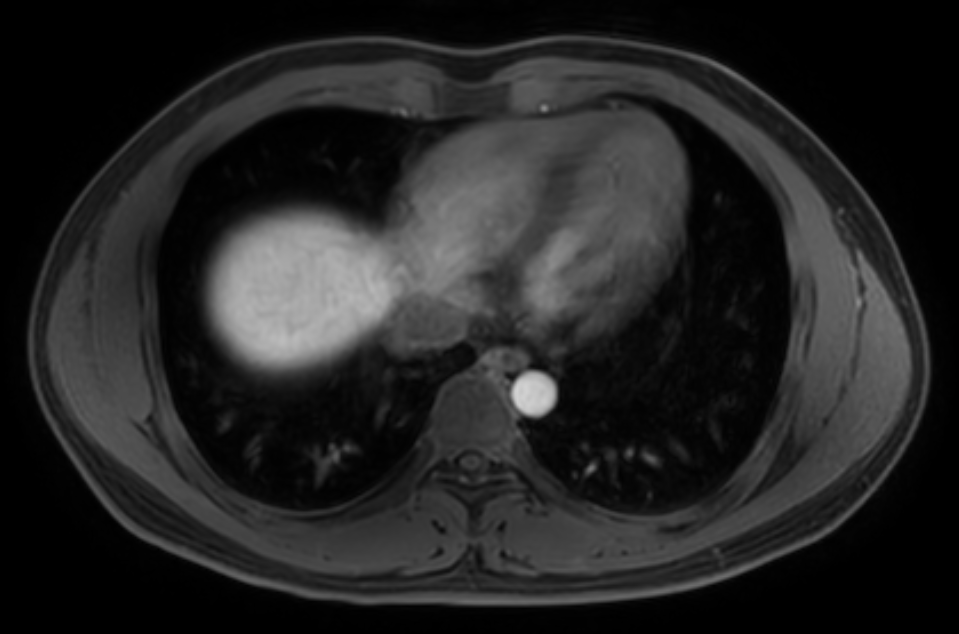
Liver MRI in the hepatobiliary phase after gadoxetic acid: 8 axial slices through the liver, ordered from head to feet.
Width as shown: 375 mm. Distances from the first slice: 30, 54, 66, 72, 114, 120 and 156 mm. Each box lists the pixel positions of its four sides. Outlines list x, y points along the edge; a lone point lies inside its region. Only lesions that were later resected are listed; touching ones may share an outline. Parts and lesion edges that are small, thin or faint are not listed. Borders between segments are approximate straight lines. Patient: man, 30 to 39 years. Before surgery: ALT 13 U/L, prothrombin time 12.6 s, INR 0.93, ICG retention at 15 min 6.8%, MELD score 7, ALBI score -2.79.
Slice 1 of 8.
Seen here: segments 4 and 8.
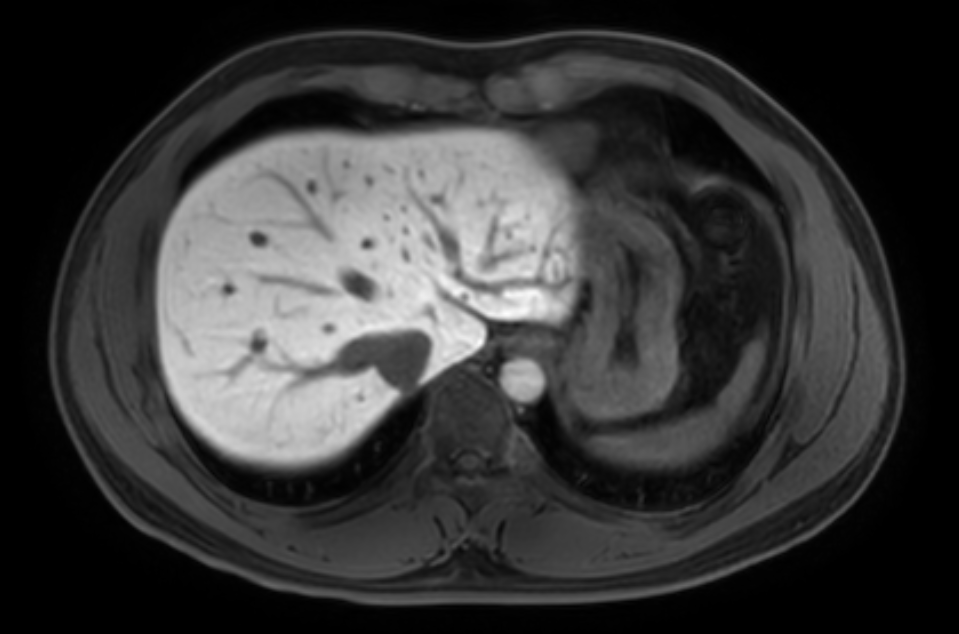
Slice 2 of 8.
Seen here: segments 1, 2, 4, 7 and 8.
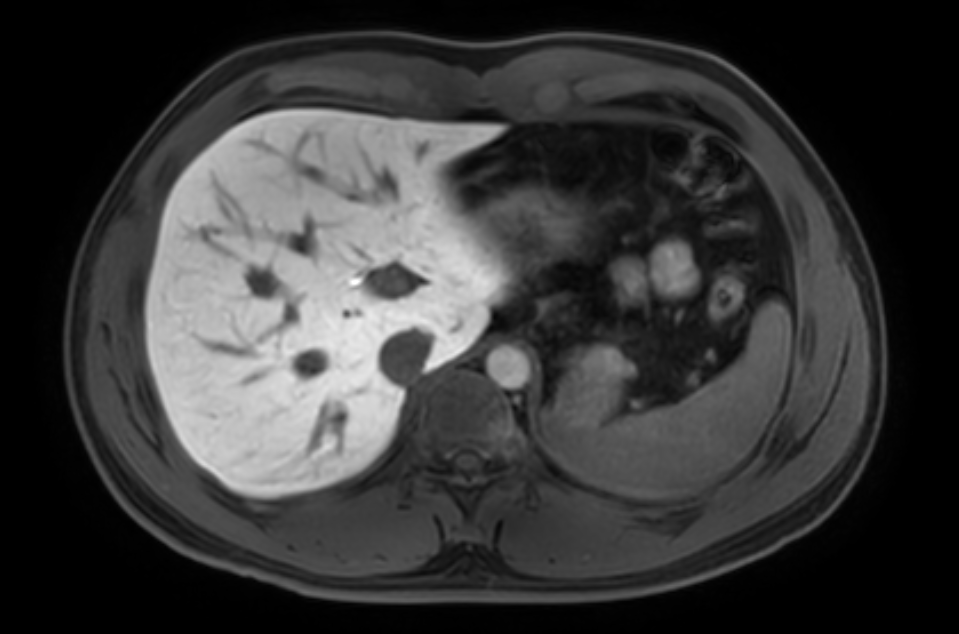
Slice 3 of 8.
Seen here: segments 1, 3, 4, 7 and 8.
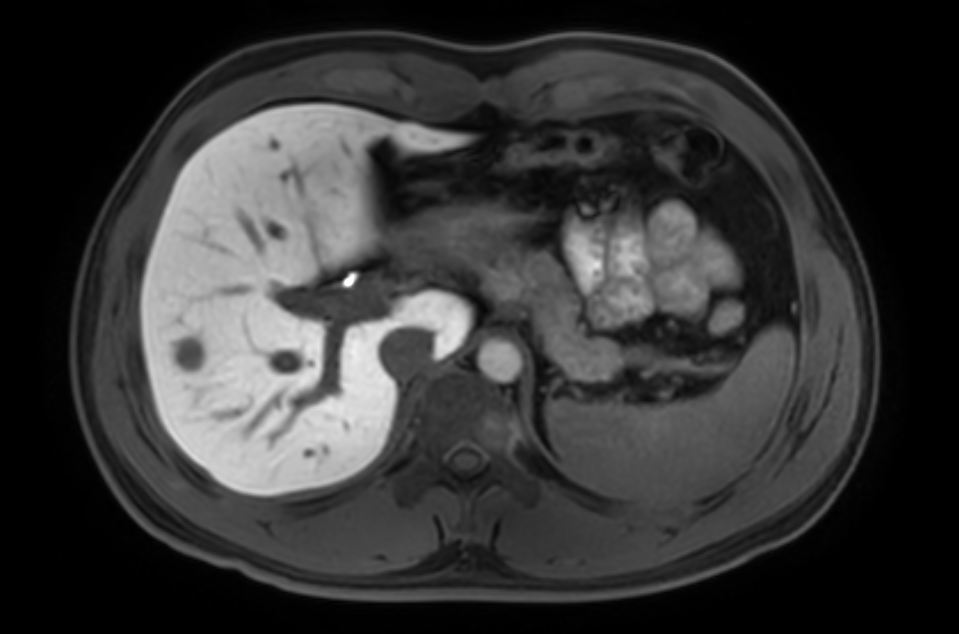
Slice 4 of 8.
Seen here: segments 1, 3, 4, 5 and 6. Liver lesion at left=173, top=338, right=204, bottom=373, located in segment 5, partly also segment 6, 15 mm across on this slice, darker than the surrounding parenchyma.
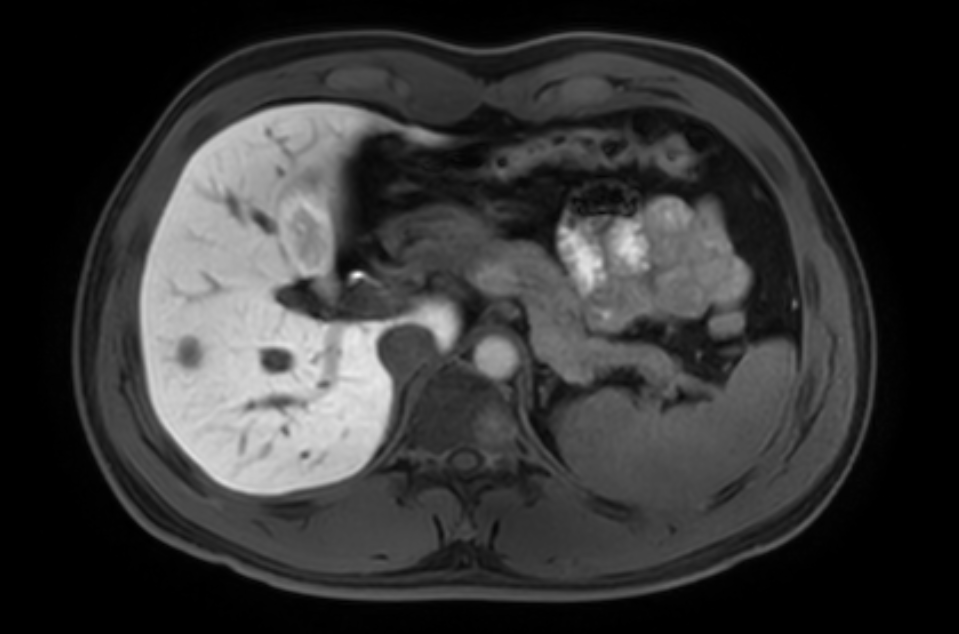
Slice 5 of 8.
Seen here: segments 1, 4, 5 and 6. Liver lesion at left=176, top=335, right=202, bottom=371, located in segment 5, extending into segment 6, 15 mm across on this slice, hypointense relative to the liver.
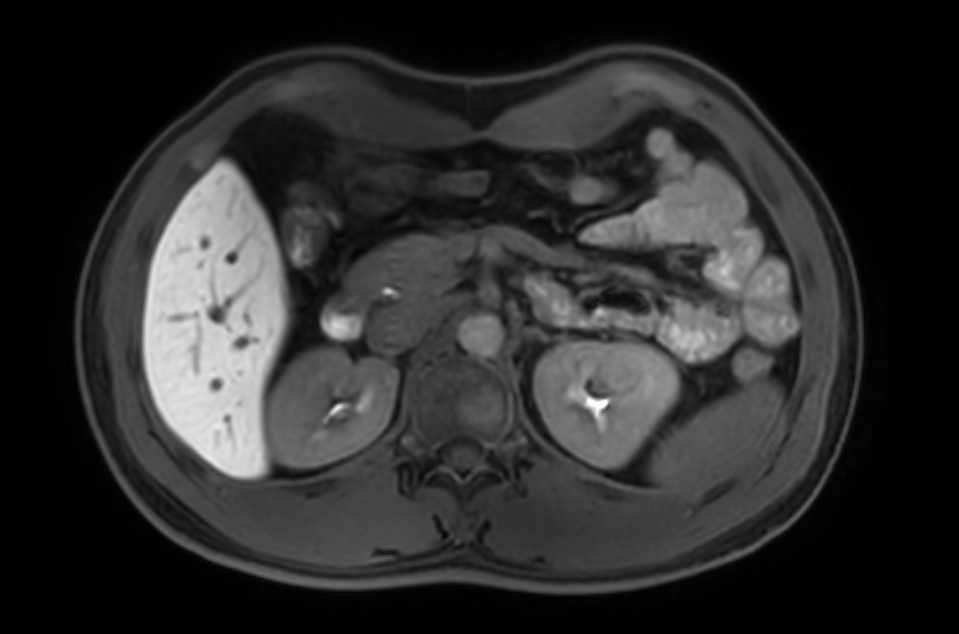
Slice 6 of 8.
Seen here: segments 5 and 6.
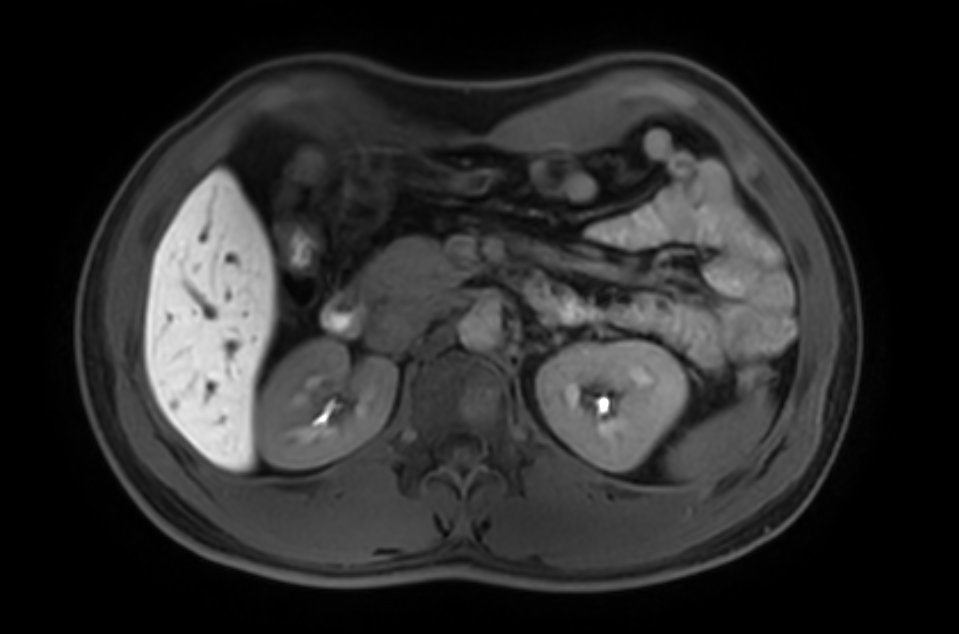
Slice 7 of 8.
Seen here: segments 5 and 6.
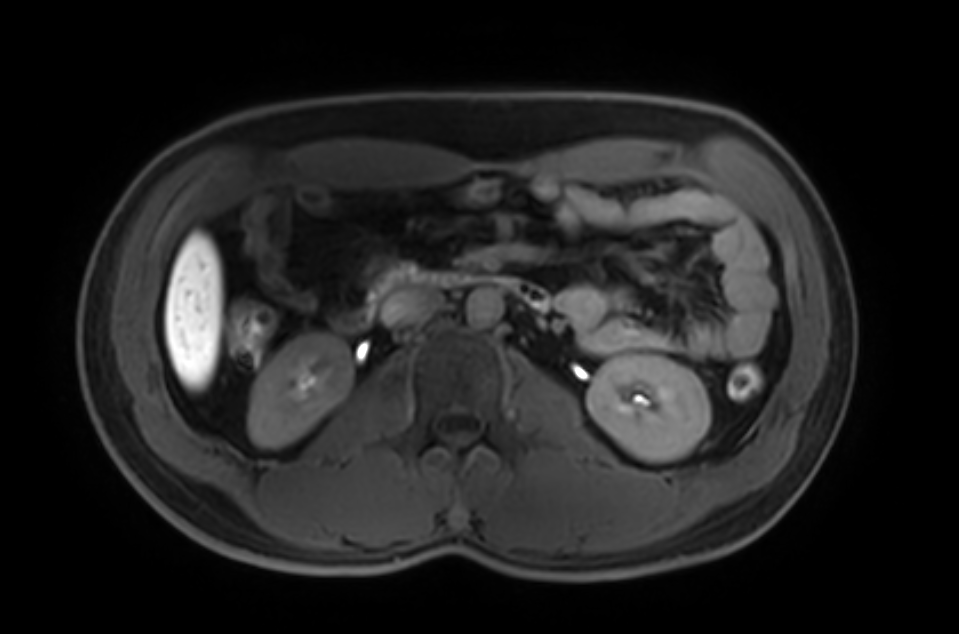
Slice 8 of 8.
Seen here: the liver.
Overall: liver lesion in segment 5, partly also segment 6, up to 15 mm across; later resected. Pathology result on record: inflammatory follicular dendritic cell sarcoma.
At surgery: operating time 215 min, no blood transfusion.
Outcome: no grade B/C post-hepatectomy liver failure.